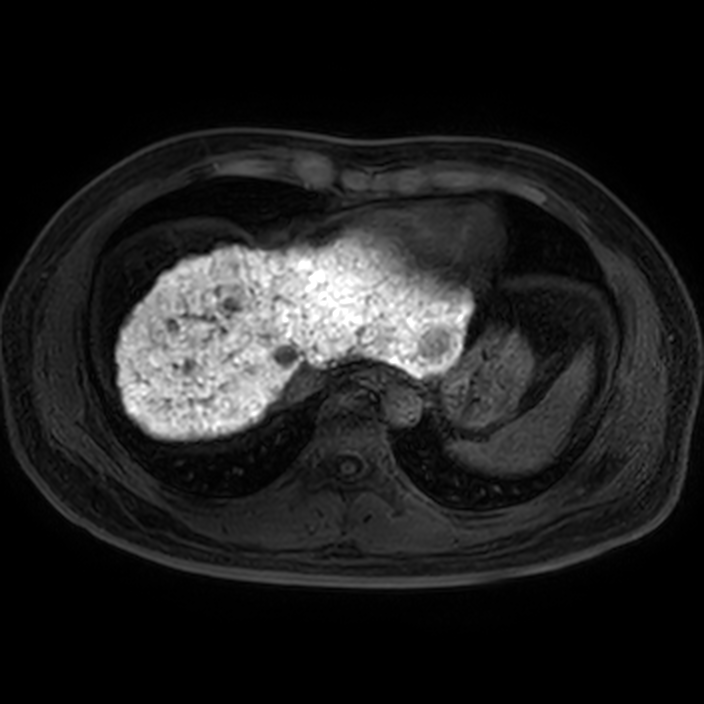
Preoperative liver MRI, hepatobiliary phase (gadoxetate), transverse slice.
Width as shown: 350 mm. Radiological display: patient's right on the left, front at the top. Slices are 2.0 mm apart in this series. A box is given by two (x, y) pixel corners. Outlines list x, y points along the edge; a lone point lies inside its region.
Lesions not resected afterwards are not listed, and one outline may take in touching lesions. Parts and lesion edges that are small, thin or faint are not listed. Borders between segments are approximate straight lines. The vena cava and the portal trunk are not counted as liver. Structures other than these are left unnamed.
The liver lies at (116, 232)-(473, 437). The spleen lies at outline (574, 360) (585, 360) (589, 377) (585, 378) (583, 395) (579, 396) (577, 409) (567, 420) (559, 443) (541, 461) (502, 471) (501, 467) (488, 467) (472, 457) (472, 446) (483, 444) (490, 434) (537, 408) (550, 386) (572, 367).
No resected lesion lies on this slice.